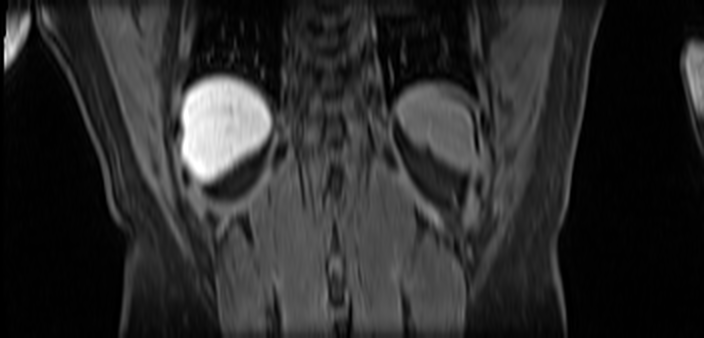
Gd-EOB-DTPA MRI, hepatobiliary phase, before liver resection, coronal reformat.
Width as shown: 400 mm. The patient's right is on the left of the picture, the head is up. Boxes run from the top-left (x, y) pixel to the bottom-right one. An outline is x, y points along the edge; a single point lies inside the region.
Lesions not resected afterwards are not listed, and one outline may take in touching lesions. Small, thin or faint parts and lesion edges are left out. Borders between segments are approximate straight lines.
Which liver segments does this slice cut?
S6 and S7.
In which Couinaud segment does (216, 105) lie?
S7.
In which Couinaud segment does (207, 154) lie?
S6.